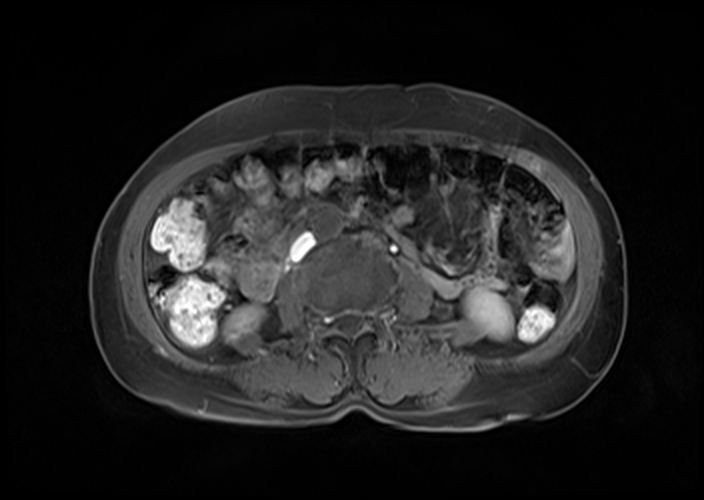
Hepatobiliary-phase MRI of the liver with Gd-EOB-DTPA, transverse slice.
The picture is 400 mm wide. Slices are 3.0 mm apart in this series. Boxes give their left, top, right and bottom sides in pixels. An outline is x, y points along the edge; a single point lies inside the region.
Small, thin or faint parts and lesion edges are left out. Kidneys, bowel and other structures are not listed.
Right paraspinal muscle group (erector spinae): outline (332, 346) (339, 346) (349, 362) (335, 401) (316, 401) (305, 391) (294, 391) (281, 403) (270, 403) (248, 393) (240, 381) (242, 368) (258, 358) (305, 352) (321, 362) (332, 355). The left paraspinal muscle group (erector spinae) lies at outline (430, 340) (445, 344) (448, 352) (459, 348) (475, 360) (469, 381) (453, 397) (427, 405) (420, 403) (419, 391) (408, 391) (399, 401) (384, 401) (370, 381) (376, 344) (385, 342) (390, 352) (399, 354) (406, 346).